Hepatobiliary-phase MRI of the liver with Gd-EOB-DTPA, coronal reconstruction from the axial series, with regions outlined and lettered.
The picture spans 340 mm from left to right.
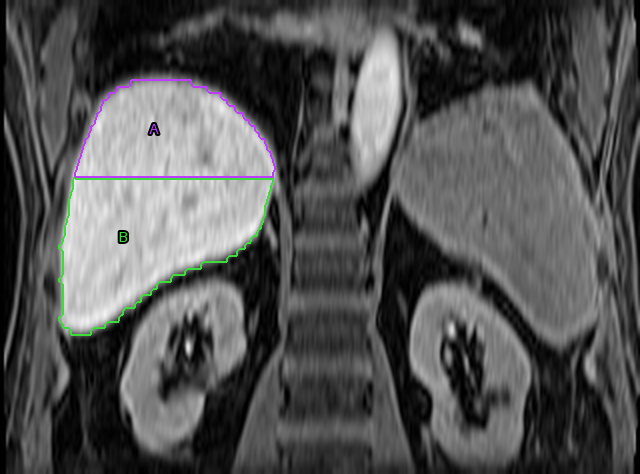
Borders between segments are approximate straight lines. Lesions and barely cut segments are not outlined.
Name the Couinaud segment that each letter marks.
A: segment 7
B: segment 6